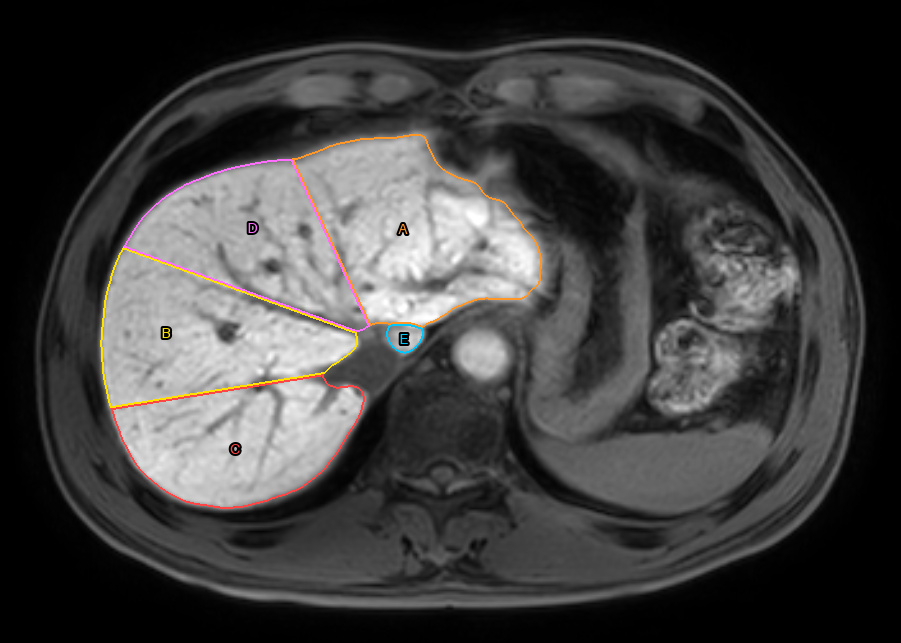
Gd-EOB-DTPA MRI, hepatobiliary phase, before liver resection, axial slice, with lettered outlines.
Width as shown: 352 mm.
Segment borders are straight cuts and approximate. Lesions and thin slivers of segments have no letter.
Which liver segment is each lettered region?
A: segment II (left lateral section, superior)
B: segment VIII (right anterior section, superior)
C: segment VII (right posterior section, superior)
D: segment IV (left medial section)
E: segment I (caudate lobe)